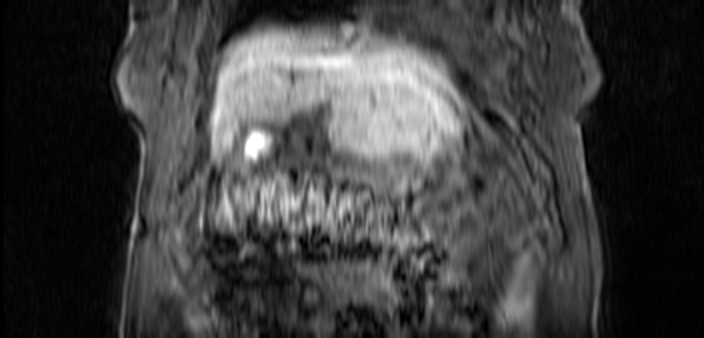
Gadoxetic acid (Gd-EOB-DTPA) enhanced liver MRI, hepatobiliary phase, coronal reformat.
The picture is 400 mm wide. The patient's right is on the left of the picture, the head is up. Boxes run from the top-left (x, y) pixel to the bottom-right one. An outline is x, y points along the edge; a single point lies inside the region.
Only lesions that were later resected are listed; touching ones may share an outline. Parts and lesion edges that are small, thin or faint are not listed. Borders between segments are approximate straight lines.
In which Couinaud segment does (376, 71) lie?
Segment 2.
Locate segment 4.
Outline 255,32 290,32 311,48 347,53 353,88 318,115 291,115 282,131 237,126 233,146 225,157 216,157 210,107 218,104 218,75 236,43.
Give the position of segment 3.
Outline 339,95 448,95 459,107 457,114 467,130 428,163 409,168 410,179 353,179 346,165 358,164 360,159 333,152 328,141 330,107.
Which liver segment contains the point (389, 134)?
Segment 3.
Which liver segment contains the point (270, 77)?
Segment 4.
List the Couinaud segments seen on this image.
Segments 2, 3 and 4.